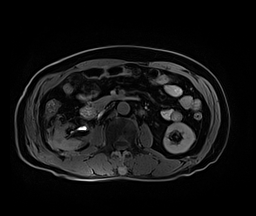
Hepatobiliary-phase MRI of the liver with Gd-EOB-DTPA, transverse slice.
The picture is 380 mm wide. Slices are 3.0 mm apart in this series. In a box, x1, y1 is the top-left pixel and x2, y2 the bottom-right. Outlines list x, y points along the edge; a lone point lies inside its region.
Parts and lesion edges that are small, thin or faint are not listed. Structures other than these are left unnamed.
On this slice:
- Right back muscle group (paraspinal): x1=63 y1=153 x2=117 y2=173
- Left back muscle group (paraspinal): x1=126 y1=153 x2=179 y2=175